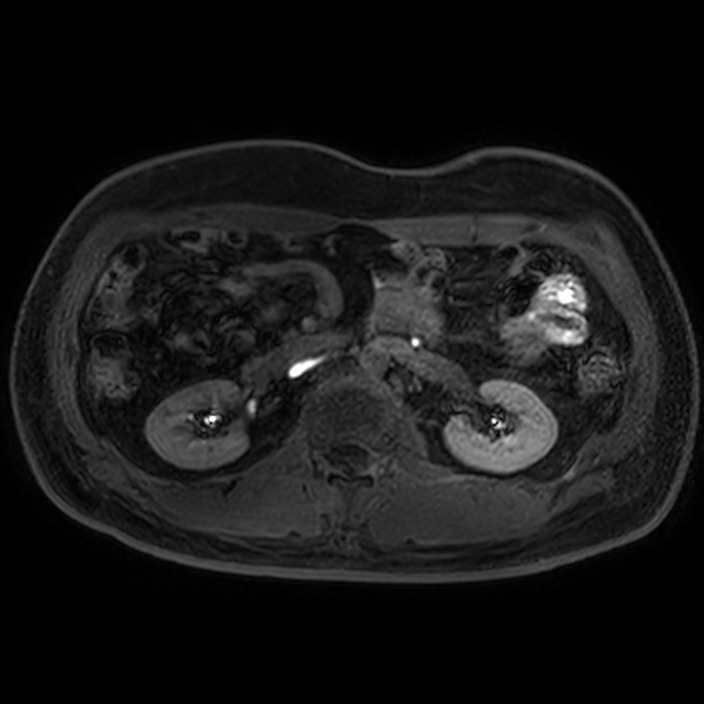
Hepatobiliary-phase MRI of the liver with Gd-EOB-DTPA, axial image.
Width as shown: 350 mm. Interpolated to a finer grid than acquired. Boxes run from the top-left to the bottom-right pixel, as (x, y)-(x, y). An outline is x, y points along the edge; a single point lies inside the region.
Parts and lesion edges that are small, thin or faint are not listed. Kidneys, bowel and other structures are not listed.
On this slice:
- Right paraspinal muscle group (erector spinae): (158, 468)-(345, 537)
- Left paraspinal muscle group (erector spinae): (356, 474)-(531, 545)